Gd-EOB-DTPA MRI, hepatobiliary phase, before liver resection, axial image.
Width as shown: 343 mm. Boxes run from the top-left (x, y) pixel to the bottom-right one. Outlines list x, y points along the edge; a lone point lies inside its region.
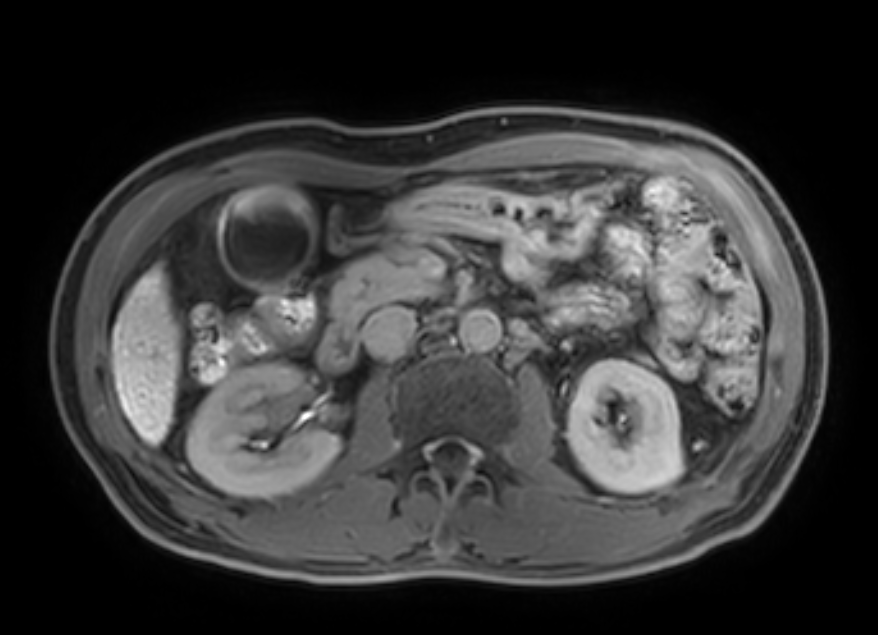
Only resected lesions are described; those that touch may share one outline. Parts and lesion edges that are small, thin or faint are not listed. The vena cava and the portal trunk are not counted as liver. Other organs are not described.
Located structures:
- Liver: (113, 259) to (178, 441)
- Right paraspinal muscle group: (368, 514)
- Left paraspinal muscle group: (524, 525)
No lesion that was later resected is cut by this slice.